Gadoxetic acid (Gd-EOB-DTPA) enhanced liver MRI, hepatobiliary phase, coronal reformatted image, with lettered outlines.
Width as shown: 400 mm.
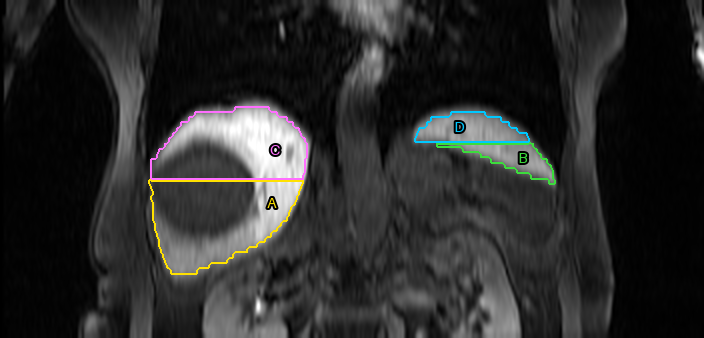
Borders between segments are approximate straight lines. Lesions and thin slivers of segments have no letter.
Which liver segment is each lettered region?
A: Couinaud segment VI
B: Couinaud segment III
C: Couinaud segment VII
D: Couinaud segment II